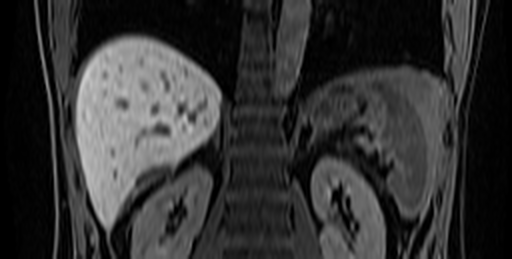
Gd-EOB-DTPA MRI, hepatobiliary phase, before liver resection, coronal reformat.
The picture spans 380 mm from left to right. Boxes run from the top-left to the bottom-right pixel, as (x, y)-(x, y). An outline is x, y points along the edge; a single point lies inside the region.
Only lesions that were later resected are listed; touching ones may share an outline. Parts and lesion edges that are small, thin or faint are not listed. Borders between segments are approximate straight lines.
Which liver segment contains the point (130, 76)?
S7.
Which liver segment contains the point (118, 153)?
S6.
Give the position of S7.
Outline (127, 32) (156, 36) (187, 61) (197, 61) (209, 69) (209, 75) (221, 90) (221, 116) (80, 116) (74, 106) (84, 65) (94, 55) (94, 49) (104, 45) (109, 36) (125, 36).
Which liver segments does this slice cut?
S6 and S7.